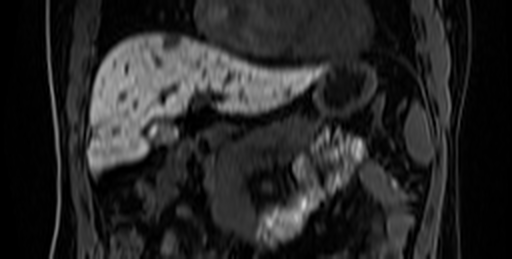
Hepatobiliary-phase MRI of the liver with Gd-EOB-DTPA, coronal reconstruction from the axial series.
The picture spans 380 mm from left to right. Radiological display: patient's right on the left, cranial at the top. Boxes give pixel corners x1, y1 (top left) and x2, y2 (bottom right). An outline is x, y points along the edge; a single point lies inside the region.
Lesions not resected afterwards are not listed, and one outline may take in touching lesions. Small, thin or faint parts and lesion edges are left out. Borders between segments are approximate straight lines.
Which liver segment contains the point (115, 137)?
Segment V (right anterior section, inferior).
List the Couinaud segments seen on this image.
Segments II, III, IV, V and VIII.
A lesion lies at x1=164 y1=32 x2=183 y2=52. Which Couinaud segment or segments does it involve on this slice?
Segment IV.
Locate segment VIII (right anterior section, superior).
x1=90 y1=32 x2=169 y2=112.
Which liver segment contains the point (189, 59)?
Segment IV (left medial section).